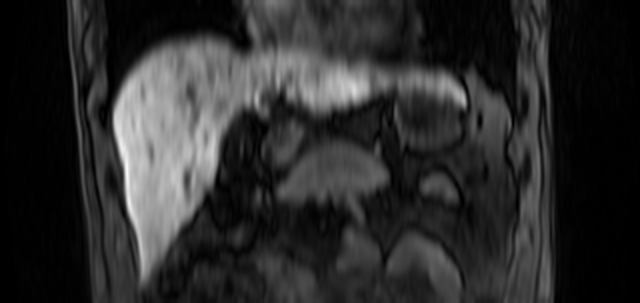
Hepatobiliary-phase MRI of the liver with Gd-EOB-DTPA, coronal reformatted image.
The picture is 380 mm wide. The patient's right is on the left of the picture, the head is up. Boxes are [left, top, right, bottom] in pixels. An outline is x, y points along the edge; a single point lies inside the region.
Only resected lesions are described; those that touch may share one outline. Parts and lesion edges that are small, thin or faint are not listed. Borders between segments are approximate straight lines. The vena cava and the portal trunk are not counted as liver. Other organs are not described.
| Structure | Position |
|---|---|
| liver | outline 195,30 210,30 231,51 333,56 379,71 448,71 457,77 459,89 379,90 340,110 311,110 302,100 293,100 285,86 261,90 256,105 243,105 229,117 219,137 211,185 165,251 143,272 114,107 142,56 161,40 |
No lesion that was later resected is cut by this slice.